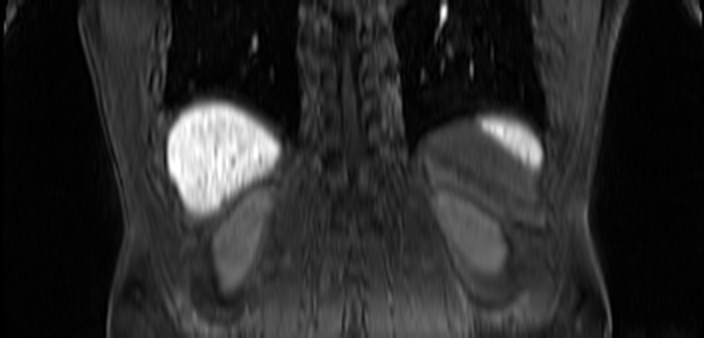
Gd-EOB-DTPA MRI, hepatobiliary phase, before liver resection, coronal reconstruction from the axial series.
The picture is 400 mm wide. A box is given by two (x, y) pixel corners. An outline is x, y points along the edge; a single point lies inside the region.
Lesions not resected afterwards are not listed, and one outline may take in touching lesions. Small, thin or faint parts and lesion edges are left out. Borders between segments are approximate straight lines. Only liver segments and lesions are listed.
S3: (516, 135). S6 lies at (208, 159). S7 lies at (214, 110).